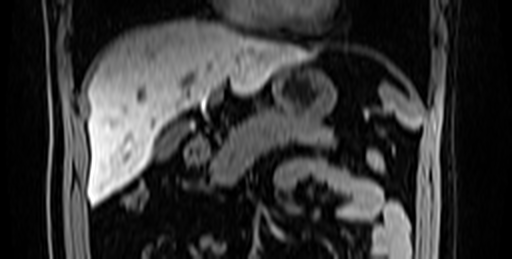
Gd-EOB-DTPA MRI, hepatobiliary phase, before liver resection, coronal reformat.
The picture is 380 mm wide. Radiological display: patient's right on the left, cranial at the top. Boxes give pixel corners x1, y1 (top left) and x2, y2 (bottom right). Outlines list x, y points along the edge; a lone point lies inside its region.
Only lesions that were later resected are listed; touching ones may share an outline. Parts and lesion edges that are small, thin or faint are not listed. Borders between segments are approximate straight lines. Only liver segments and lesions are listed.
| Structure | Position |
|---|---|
| segment II (left lateral section, superior) | outline 238,36 272,40 275,45 295,45 297,49 303,49 311,55 300,64 282,64 280,68 274,68 264,80 230,80 238,55 |
| segment III (left lateral section, inferior) | outline 230,81 263,81 263,83 252,92 235,92 |
| segment IV (left medial section) | outline 193,24 220,24 222,28 236,32 237,55 229,80 219,84 205,98 203,104 195,104 190,108 188,90 194,63 |
| segment V (right anterior section, inferior) | outline 91,113 177,114 171,120 167,120 153,138 149,160 143,168 119,189 113,189 101,201 90,201 88,197 92,164 92,146 88,132 |
| segment VIII (right anterior section, superior) | outline 171,20 188,20 191,25 193,63 187,90 189,108 178,113 92,112 88,90 102,57 114,41 119,40 125,32 141,28 143,24 169,24 |